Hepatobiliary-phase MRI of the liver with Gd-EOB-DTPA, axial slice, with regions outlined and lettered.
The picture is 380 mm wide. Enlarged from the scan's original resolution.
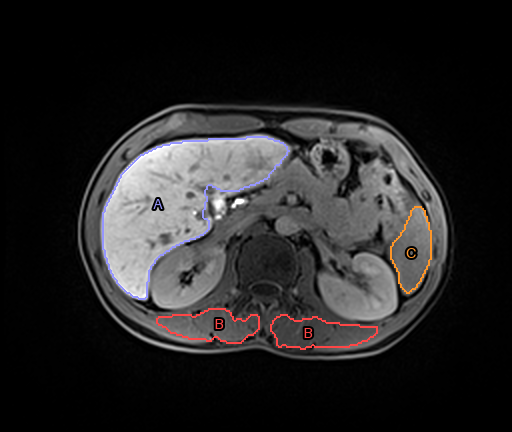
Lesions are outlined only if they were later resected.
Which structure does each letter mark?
A: liver
B: back muscle group (paraspinal)
C: spleen